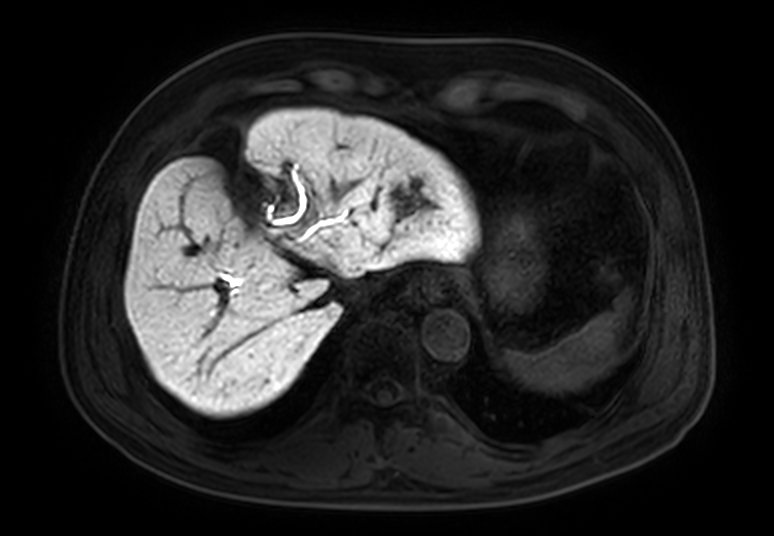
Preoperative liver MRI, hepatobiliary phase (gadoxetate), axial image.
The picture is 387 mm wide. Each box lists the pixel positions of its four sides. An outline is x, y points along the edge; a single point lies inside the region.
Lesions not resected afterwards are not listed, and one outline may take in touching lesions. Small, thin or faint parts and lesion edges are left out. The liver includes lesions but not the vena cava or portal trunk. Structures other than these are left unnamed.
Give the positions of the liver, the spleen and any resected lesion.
Liver: left=126, top=110, right=475, bottom=415. The spleen is seen at outline (624, 292) (633, 296) (635, 311) (619, 349) (601, 375) (590, 377) (575, 389) (540, 389) (516, 377) (506, 359) (508, 352) (529, 354) (530, 358) (551, 352) (560, 342) (581, 334) (602, 312) (609, 312). The liver lesion is seen at left=384, top=172, right=441, bottom=227, longest diameter 31 mm here, darker than the surrounding parenchyma.